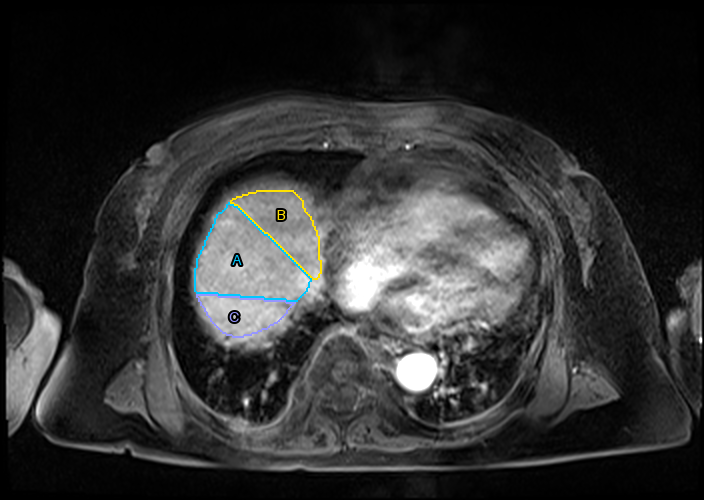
Liver MRI in the hepatobiliary phase after gadoxetic acid, axial image, with regions outlined and lettered.
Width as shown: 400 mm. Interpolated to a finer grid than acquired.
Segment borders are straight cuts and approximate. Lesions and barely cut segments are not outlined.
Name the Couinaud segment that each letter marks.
A: segment VIII
B: segment IV
C: segment VII